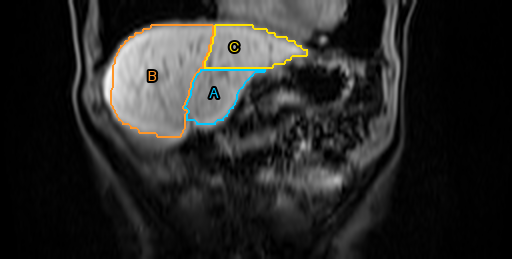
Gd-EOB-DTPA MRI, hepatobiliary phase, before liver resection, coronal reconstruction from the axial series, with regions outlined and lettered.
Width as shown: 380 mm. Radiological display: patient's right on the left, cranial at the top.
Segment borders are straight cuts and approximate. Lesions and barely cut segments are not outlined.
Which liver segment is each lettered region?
A: segment III (left lateral section, inferior)
B: segment IV (left medial section)
C: segment II (left lateral section, superior)